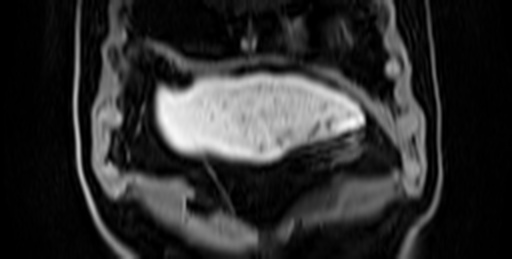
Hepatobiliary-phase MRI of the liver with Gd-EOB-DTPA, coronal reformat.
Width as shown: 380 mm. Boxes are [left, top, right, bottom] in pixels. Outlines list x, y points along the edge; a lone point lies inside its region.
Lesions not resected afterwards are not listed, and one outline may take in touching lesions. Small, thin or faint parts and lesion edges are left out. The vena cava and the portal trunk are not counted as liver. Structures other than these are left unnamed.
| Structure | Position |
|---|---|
| liver | [148, 69, 369, 165] |
No lesion that was later resected is cut by this slice.